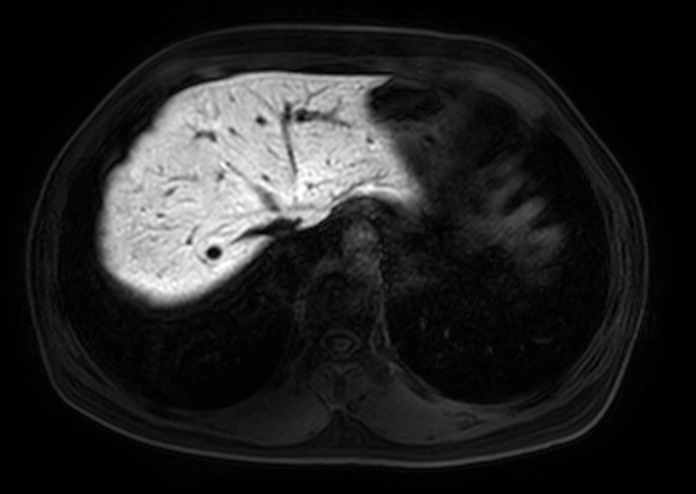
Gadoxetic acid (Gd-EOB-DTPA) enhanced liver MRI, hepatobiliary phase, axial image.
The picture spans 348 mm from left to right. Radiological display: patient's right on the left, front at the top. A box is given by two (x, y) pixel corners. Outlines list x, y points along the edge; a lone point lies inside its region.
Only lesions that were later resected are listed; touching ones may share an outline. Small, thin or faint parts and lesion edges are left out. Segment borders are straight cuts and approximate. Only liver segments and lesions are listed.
Anatomy and findings:
- Segment 1: outline (296, 208) (303, 208) (304, 210) (311, 210) (312, 212) (325, 212) (327, 215) (319, 223) (310, 227) (303, 235) (296, 235) (294, 233) (294, 228) (300, 218) (295, 215) (290, 215) (290, 212)
- Segment 2: outline (244, 74) (391, 76) (376, 83) (363, 103) (369, 106) (369, 117) (383, 126) (409, 168) (421, 196) (419, 213) (399, 197) (348, 195) (329, 213) (296, 207) (284, 217) (232, 83) (234, 76)
- Segment 4: outline (226, 78) (231, 78) (283, 217) (274, 219) (264, 209) (172, 105) (182, 92)
- Segment 7: outline (264, 234) (271, 234) (281, 241) (274, 243) (257, 263) (240, 271) (229, 281) (224, 277) (187, 301) (158, 303) (144, 299) (116, 275)
- Segment 8: outline (170, 104) (273, 219) (270, 217) (261, 230) (263, 235) (114, 273) (102, 251) (102, 222) (110, 184) (126, 167) (134, 146) (152, 133) (156, 118)
No resected lesion lies on this slice.